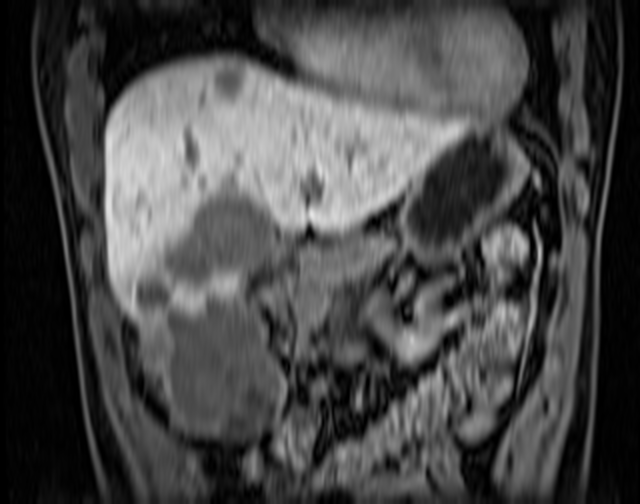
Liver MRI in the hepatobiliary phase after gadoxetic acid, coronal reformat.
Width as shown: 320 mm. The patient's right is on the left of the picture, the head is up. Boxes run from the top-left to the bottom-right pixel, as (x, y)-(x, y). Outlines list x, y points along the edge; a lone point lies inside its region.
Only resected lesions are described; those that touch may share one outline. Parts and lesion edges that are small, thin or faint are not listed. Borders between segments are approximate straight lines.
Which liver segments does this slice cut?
Couinaud segments II, III, IV, V and VIII.
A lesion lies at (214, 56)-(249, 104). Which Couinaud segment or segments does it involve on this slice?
Couinaud segment VIII with extension into Couinaud segment IV.
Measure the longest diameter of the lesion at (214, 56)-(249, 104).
About 28 mm.
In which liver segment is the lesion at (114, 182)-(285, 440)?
Couinaud segment V.
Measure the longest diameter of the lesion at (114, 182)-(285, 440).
About 133 mm.
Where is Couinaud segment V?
(106, 188)-(285, 440).
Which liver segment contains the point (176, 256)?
Couinaud segment V.
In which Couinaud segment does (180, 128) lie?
Couinaud segment VIII.